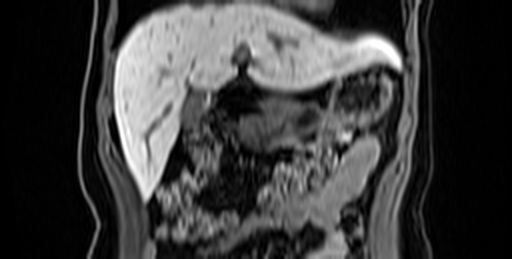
Liver MRI in the hepatobiliary phase after gadoxetic acid, coronal reformatted image.
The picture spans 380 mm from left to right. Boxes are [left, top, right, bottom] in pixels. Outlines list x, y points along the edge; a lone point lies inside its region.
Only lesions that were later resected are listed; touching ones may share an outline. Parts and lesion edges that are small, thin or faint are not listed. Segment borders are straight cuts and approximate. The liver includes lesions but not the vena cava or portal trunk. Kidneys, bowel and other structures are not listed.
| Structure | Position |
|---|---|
| liver | outline 171,4 268,4 336,40 357,40 371,32 382,36 399,59 396,64 374,60 312,88 269,88 248,71 254,59 252,49 234,48 234,76 218,88 187,90 161,176 151,193 142,197 116,120 116,61 134,25 |